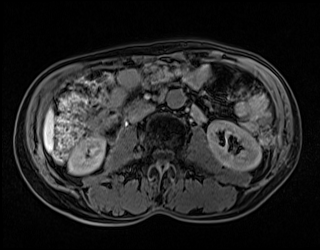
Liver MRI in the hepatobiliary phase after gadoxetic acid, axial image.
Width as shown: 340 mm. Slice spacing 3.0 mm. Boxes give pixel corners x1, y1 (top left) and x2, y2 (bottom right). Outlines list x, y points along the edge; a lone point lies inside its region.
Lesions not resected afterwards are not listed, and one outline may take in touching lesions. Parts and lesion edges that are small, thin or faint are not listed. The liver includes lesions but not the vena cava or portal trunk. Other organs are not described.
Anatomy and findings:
- Liver: x1=43 y1=108 x2=53 y2=151
- Right paraspinal musculature: x1=89 y1=177 x2=160 y2=215
- Left paraspinal musculature: x1=166 y1=178 x2=236 y2=211